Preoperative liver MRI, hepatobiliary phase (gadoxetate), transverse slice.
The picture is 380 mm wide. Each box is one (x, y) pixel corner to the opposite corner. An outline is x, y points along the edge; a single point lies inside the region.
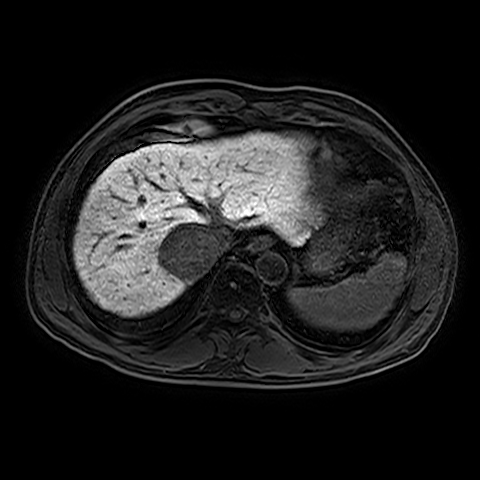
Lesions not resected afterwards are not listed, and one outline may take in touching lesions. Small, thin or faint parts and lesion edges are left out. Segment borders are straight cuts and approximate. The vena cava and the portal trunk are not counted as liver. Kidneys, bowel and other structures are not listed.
Liver: (74, 132) to (320, 316). The spleen lies at outline 392,257 400,258 404,264 402,284 396,296 378,315 378,318 368,324 339,328 312,318 291,299 291,292 295,289 330,289 346,281 363,279 371,269. The hepatic lesion occupies (159, 224) to (224, 280), located in segment VII with extension into segment VIII, measuring 55 mm on this slice, darker than the surrounding parenchyma.